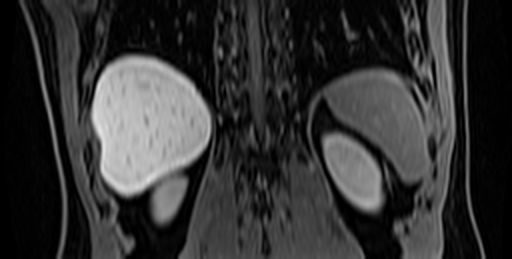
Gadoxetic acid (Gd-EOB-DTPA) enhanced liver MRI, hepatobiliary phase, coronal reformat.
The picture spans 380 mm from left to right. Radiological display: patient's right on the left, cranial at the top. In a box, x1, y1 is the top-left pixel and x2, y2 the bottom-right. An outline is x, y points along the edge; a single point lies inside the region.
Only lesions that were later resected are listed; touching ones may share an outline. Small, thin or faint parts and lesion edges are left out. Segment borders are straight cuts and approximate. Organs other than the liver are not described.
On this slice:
- Segment VI: (146, 133)
- Segment VII: (131, 72)